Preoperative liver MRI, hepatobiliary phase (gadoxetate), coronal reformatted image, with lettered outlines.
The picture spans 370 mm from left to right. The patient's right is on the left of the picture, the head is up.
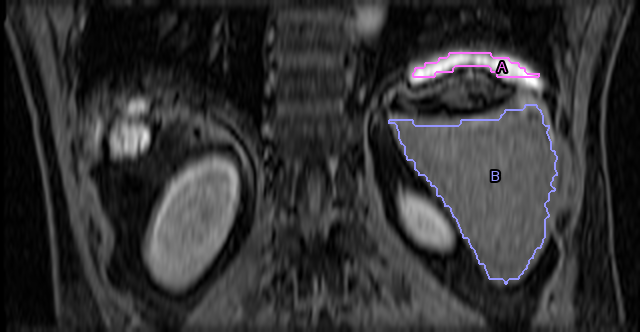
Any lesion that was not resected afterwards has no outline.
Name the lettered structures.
A: liver
B: spleen